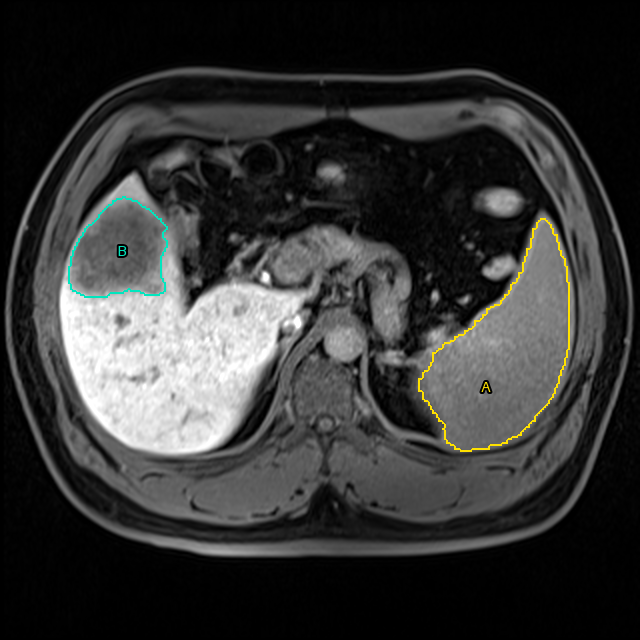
Hepatobiliary-phase MRI of the liver with Gd-EOB-DTPA, transverse slice, with regions outlined and lettered.
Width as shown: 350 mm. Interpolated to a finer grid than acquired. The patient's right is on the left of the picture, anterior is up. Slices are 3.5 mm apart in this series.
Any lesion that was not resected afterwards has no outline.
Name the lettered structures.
A: spleen
B: liver lesion (later resected)